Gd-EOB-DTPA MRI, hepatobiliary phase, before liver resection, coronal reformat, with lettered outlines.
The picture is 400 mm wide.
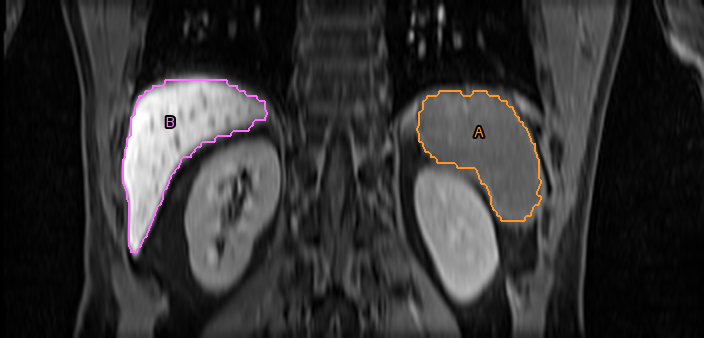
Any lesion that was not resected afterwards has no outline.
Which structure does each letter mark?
A: spleen
B: liver